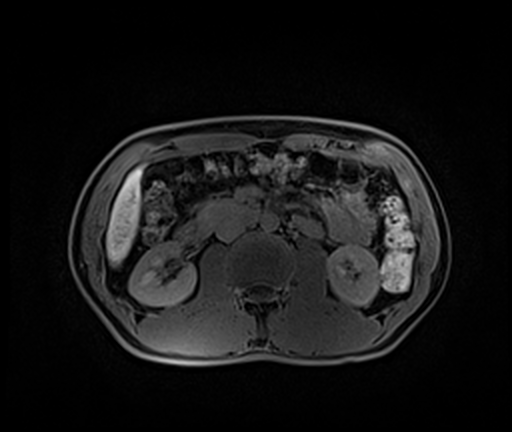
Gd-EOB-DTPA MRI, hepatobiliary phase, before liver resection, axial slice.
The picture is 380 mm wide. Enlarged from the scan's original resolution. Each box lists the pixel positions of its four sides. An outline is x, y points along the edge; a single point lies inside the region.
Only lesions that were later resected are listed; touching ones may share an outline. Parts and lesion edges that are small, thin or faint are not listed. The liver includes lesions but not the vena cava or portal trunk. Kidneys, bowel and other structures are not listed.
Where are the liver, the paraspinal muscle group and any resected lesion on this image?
Liver: outline (138, 168) (141, 170) (141, 175) (139, 176) (137, 223) (127, 253) (119, 261) (112, 261) (108, 255) (108, 246) (106, 245) (112, 210) (126, 178). The right paraspinal muscle group lies at outline (218, 304) (233, 304) (242, 314) (255, 320) (253, 339) (245, 344) (245, 353) (224, 353) (212, 357) (176, 351) (146, 339) (138, 327) (142, 323) (142, 318) (148, 314) (197, 314). The left paraspinal muscle group lies at outline (292, 298) (320, 314) (377, 320) (377, 331) (369, 341) (341, 351) (280, 351) (270, 343) (266, 326) (272, 316) (285, 312) (290, 307).
This slice passes through no resected lesion.